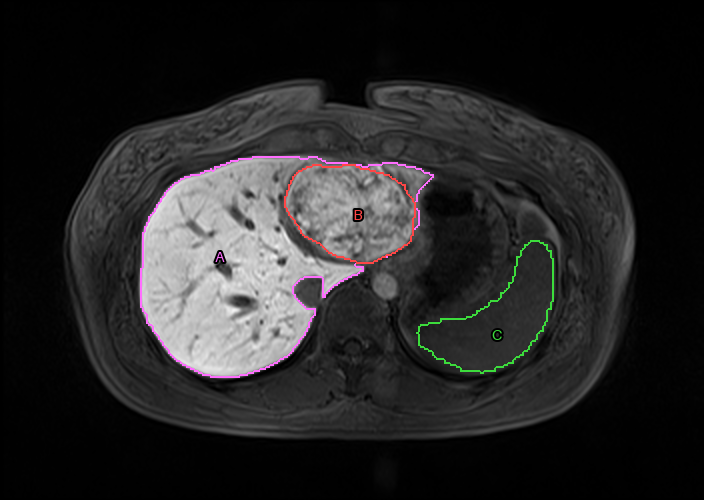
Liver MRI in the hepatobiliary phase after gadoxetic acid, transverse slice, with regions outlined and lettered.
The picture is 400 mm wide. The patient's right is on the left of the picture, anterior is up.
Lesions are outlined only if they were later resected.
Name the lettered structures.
A: liver
B: lesion (later resected)
C: spleen